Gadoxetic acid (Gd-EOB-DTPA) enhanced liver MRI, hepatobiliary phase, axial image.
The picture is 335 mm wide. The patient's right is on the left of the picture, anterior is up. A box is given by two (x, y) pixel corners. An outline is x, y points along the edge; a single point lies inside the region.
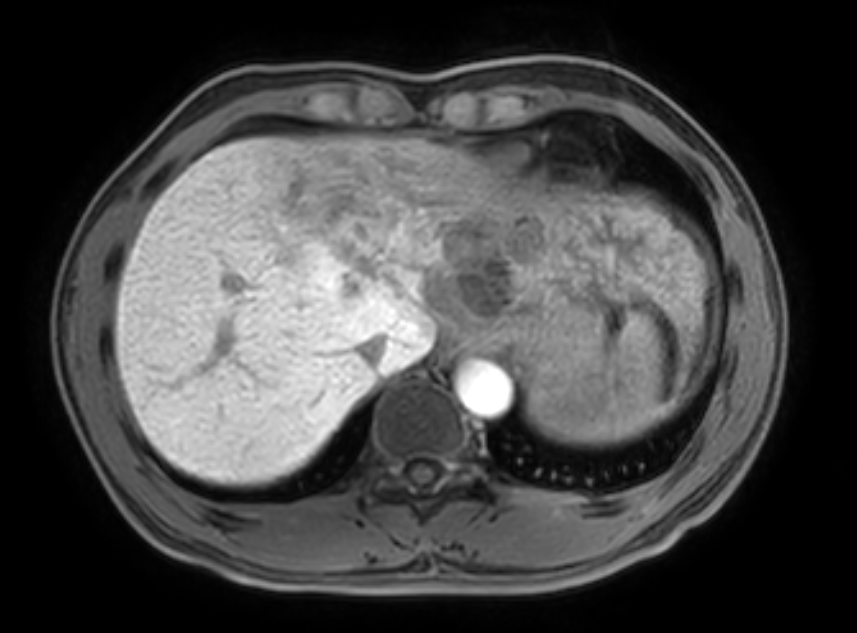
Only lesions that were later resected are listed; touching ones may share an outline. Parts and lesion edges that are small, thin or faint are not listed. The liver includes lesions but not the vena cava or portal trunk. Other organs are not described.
{"liver": "(114, 136)-(708, 485)", "spleen": "(543, 319)-(658, 439)", "hepatic lesion": "(421, 217)-(546, 331); 54 mm across on this slice"}